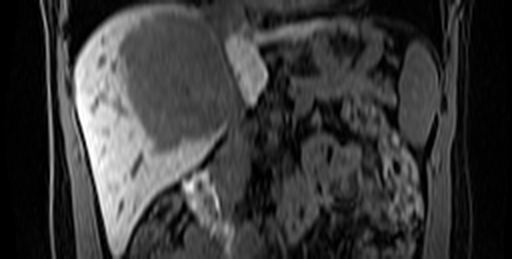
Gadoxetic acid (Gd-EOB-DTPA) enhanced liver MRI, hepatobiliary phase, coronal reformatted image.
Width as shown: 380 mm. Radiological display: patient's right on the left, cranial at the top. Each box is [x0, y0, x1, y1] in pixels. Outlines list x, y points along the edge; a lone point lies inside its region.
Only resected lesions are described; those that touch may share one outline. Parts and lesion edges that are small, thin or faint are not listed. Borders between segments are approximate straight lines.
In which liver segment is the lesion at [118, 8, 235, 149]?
S8, partly also S5.
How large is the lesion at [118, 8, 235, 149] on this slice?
About 112 mm.
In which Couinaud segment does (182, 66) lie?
S8.
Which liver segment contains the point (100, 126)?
S6.
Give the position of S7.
Outline 142,0 155,5 153,15 143,15 131,29 137,35 125,35 127,47 109,57 113,65 139,69 111,74 124,77 137,99 115,102 125,108 78,108 76,65 82,49 111,16.
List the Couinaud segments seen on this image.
S1, S2, S5, S6, S7 and S8.
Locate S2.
Outline 309,20 334,20 335,23 331,27 319,27 317,31 303,35 301,39 265,39 259,48 256,41 248,35 248,32 262,32 264,36 269,36 285,24 307,24.
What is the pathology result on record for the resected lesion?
Hepatocellular carcinoma.